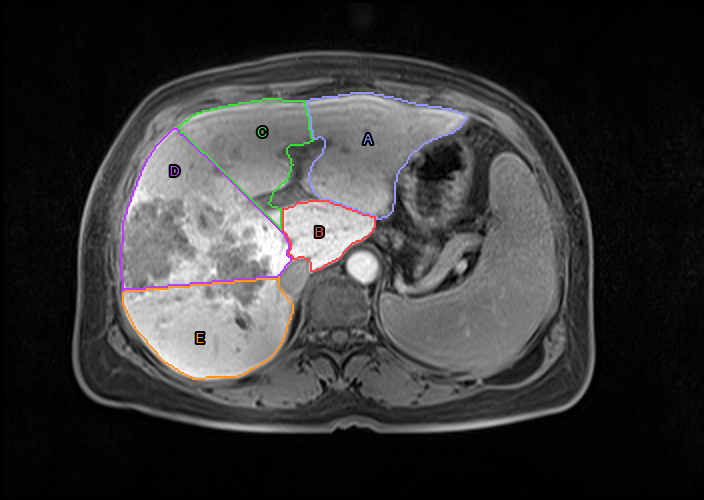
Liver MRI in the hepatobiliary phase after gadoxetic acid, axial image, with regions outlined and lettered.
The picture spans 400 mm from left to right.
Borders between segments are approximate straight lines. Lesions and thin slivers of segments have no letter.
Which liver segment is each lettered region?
A: S2
B: S1
C: S4
D: S8
E: S7